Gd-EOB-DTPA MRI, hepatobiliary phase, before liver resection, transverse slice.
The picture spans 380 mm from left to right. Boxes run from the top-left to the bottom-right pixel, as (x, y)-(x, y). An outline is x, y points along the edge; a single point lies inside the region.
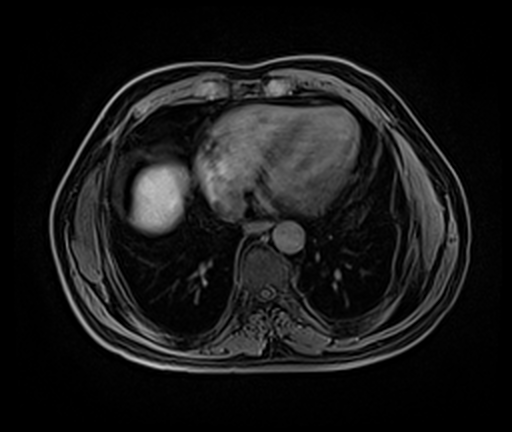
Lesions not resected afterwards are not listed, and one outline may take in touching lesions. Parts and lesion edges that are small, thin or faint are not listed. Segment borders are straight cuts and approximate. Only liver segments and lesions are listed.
Segment IV is seen at (170, 173). Segment VIII lies at (157, 206).